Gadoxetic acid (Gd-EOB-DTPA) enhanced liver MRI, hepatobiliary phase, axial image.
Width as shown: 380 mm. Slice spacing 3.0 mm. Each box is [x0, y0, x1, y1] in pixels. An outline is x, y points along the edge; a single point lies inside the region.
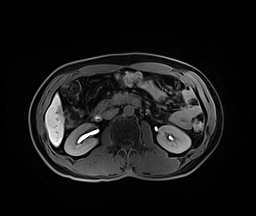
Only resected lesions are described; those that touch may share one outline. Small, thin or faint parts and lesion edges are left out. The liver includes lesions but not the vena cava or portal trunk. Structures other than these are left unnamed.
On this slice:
- Liver: [45, 94, 63, 145]
- Right paraspinal muscle group (erector spinae): [72, 153, 124, 173]
- Left paraspinal muscle group (erector spinae): [130, 151, 178, 172]
No lesion that was later resected is cut by this slice.